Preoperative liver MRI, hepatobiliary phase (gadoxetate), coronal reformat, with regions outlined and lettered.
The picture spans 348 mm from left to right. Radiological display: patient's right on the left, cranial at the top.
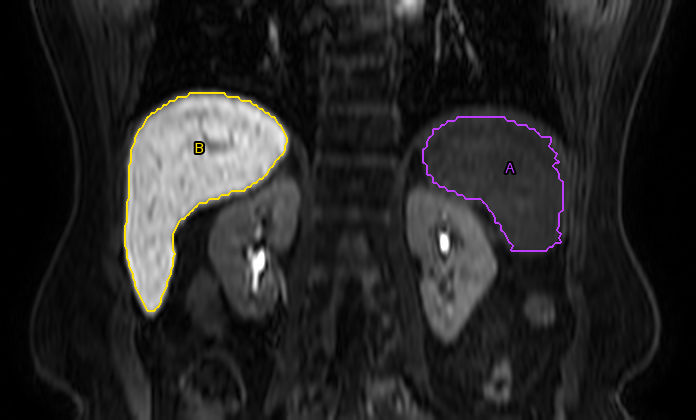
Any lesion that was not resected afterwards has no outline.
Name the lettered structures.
A: spleen
B: liver